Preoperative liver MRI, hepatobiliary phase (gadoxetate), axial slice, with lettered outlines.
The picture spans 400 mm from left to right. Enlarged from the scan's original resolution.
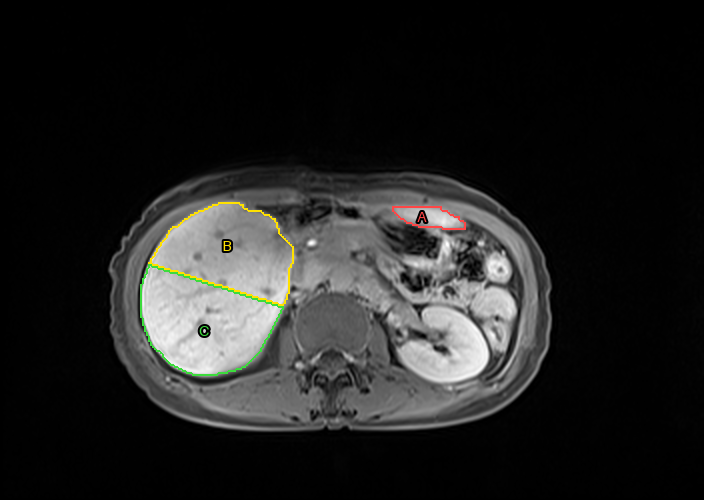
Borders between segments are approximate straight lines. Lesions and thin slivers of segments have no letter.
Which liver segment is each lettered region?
A: segment III
B: segment V
C: segment VI